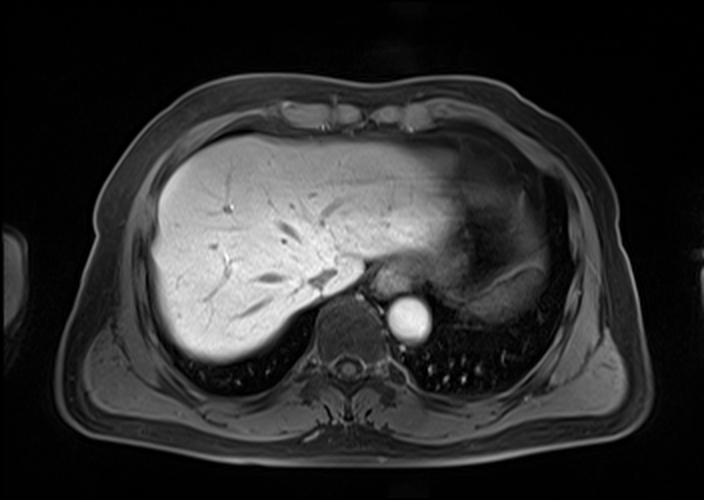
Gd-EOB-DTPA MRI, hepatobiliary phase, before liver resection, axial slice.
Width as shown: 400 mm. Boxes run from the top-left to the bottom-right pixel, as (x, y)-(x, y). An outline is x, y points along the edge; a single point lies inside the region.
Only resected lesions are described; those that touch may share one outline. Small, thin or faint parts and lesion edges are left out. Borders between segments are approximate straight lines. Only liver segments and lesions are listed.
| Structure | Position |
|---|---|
| segment I | (324, 258)-(363, 295) |
| segment II | (336, 144)-(443, 259) |
| segment IV | outline (242, 136) (257, 136) (274, 144) (335, 144) (339, 168) (339, 259) (333, 267) (324, 269) (208, 147) (220, 140) |
| segment VII | (156, 274)-(319, 361) |
| segment VIII | outline (206, 146) (323, 268) (311, 283) (156, 273) (152, 244) (156, 241) (160, 196) (174, 172) |
This slice passes through no resected lesion.